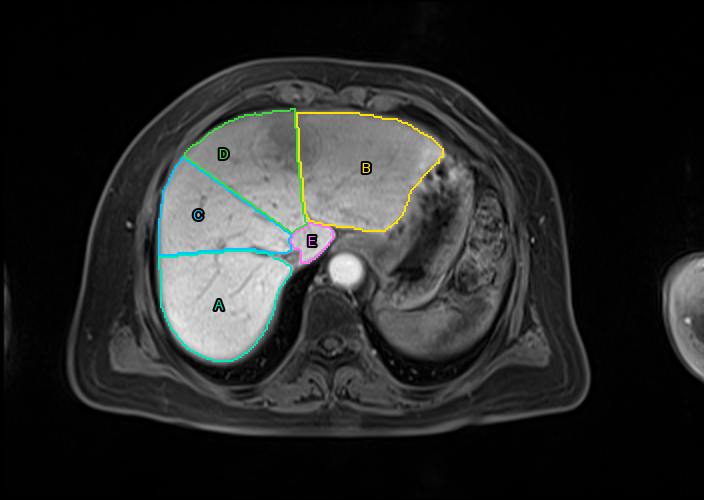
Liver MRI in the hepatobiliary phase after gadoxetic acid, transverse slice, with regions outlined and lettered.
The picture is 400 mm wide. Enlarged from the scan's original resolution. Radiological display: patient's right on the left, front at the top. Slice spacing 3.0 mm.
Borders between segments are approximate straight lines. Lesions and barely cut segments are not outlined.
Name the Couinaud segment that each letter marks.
A: segment VII
B: segment II
C: segment VIII
D: segment IV
E: segment I